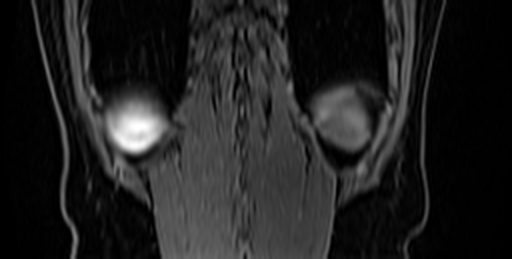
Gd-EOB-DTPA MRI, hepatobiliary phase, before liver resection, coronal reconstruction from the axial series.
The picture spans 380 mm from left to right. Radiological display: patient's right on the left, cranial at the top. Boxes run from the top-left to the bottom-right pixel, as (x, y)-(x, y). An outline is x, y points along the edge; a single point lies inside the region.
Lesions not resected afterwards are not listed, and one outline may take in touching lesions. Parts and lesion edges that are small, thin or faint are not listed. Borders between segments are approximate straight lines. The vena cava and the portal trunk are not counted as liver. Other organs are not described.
Anatomy and findings:
- Liver: (116, 117)-(157, 149)
- Spleen: (312, 89)-(373, 149)